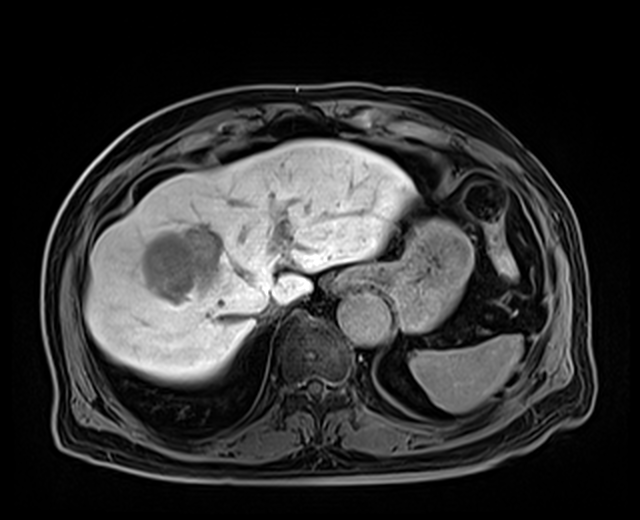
Gadoxetic acid (Gd-EOB-DTPA) enhanced liver MRI, hepatobiliary phase, axial image.
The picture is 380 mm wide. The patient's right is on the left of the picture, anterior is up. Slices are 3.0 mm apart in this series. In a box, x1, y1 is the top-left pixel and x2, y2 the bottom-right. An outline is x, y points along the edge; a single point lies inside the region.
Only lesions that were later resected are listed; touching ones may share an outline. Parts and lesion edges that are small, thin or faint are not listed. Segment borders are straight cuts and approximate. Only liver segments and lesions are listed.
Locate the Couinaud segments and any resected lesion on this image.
Segment I is seen at outline 286,272 305,274 313,284 313,289 307,295 302,295 291,303 282,305 272,299 270,288 274,285 278,274 285,274. Segment II lies at outline 296,140 341,140 357,144 387,158 413,180 419,197 387,230 383,247 375,257 330,265 317,271 294,269 288,142. Segment IV lies at outline 286,142 291,186 293,269 282,269 270,283 228,251 158,182 180,172 225,168. Segment VII is seen at outline 238,314 253,314 255,325 237,344 227,369 219,377 199,385 172,385 110,357 96,343 90,329 90,324 98,322 217,318. Segment VIII is seen at outline 156,184 244,266 271,284 269,301 263,309 255,313 217,317 97,323 86,319 84,298 92,242 110,222 127,212. The hepatic lesion occupies outline 198,222 209,224 209,231 215,232 221,240 225,250 219,262 221,273 217,283 203,297 194,289 187,294 187,303 174,307 156,299 146,289 144,250 154,234 185,230, in segment VIII, 54 mm across on this slice, hypointense relative to the liver.